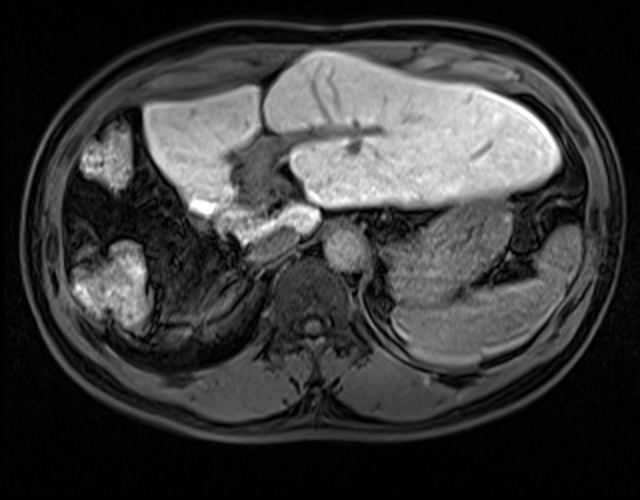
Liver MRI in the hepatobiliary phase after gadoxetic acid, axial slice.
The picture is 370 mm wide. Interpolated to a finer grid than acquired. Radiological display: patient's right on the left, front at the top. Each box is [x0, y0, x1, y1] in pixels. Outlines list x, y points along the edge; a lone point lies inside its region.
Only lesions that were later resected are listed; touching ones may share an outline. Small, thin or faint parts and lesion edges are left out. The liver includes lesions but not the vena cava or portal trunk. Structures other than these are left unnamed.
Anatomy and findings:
- Liver: [146, 86, 261, 203] and [256, 52, 557, 233]
- Spleen: outline 568,228 579,236 573,271 549,313 523,337 485,351 446,355 443,351 432,351 410,341 398,329 394,319 398,308 447,312 480,294 535,280 548,242